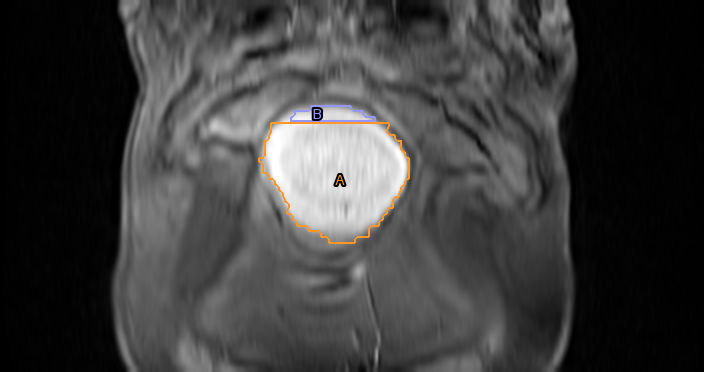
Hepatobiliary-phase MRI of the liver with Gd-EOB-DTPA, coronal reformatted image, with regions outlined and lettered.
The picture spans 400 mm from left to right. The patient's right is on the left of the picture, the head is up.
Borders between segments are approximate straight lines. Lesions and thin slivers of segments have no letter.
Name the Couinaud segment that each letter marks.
A: Couinaud segment III
B: Couinaud segment II